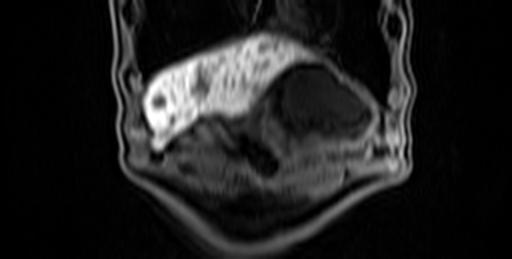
Liver MRI in the hepatobiliary phase after gadoxetic acid, coronal reconstruction from the axial series.
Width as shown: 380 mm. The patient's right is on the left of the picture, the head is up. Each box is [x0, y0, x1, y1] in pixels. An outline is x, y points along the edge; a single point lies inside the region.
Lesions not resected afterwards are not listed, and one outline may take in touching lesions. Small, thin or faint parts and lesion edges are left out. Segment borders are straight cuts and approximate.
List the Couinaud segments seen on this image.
Segments II, III and IV.
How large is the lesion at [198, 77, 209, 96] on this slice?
About 15 mm.
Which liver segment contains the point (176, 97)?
Segment IV.
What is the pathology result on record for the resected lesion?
Hepatic metastasis.